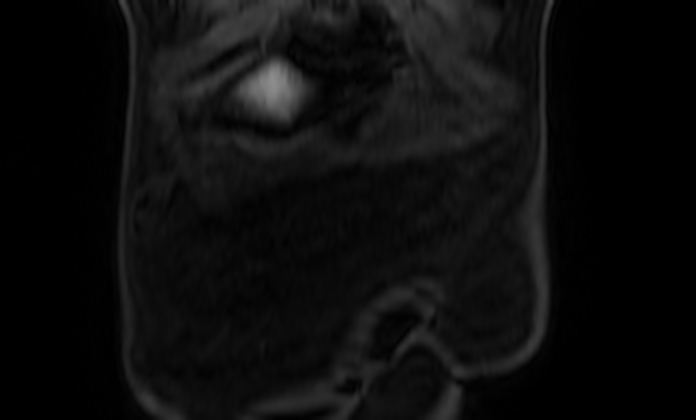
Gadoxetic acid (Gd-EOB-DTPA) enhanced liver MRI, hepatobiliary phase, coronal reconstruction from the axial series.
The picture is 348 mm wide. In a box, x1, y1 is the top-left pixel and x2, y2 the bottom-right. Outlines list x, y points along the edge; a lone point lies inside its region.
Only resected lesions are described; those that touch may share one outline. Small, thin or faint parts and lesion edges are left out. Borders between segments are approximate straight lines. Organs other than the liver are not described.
Couinaud segment II: (273, 73).